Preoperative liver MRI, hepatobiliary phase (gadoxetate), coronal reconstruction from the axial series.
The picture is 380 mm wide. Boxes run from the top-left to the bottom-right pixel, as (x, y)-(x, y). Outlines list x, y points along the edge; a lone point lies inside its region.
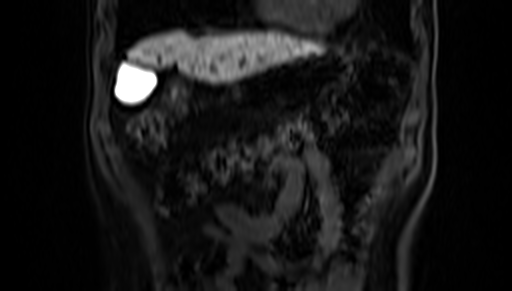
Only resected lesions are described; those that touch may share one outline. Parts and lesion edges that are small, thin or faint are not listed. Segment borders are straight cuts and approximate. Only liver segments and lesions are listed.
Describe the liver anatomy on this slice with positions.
S2 lies at (225, 44). S3 is seen at (215, 70). S4 is seen at (165, 49).
This slice passes through no resected lesion.